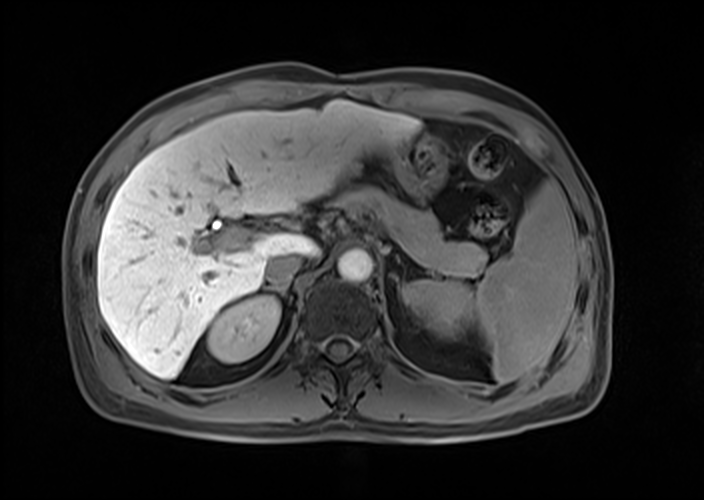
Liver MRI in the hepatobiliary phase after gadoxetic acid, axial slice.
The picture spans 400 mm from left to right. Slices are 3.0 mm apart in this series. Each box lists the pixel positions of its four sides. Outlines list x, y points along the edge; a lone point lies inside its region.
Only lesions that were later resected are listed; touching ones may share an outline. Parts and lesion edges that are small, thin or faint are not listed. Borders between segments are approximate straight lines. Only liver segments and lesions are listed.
Couinaud segment I lies at (271, 244). Couinaud segment III lies at (283, 157). Couinaud segment IV lies at (199, 163). Couinaud segment V lies at (149, 230). Couinaud segment VI lies at (157, 320).